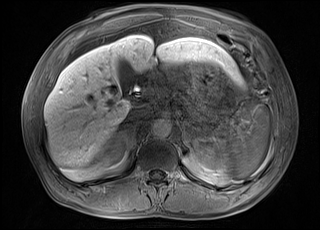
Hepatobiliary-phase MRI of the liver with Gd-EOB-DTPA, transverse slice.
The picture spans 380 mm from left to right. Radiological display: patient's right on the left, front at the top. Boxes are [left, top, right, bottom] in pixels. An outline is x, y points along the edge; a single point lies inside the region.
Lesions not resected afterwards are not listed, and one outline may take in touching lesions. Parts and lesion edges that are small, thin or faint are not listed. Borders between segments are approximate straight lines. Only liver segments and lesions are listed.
Segment III (left lateral section, inferior) lies at outline 183,38 205,40 221,48 233,60 241,81 238,82 233,79 220,64 211,60 186,60 168,63 159,57 157,48 161,44. Segment IV (left medial section) is seen at outline 133,35 147,37 153,44 153,51 151,55 153,62 150,66 140,70 137,70 125,58 118,58 110,46 110,44. Segment V (right anterior section, inferior) is seen at outline 107,45 109,45 117,58 115,77 117,79 121,93 127,101 129,101 128,108 54,89 60,74 65,68 84,54. Segment VI (right posterior section, inferior) is seen at outline 53,90 62,91 78,97 96,100 128,109 128,113 119,123 114,126 99,150 82,165 73,167 61,166 54,161 51,155 48,130 44,117 44,107.
No resected lesion lies on this slice.